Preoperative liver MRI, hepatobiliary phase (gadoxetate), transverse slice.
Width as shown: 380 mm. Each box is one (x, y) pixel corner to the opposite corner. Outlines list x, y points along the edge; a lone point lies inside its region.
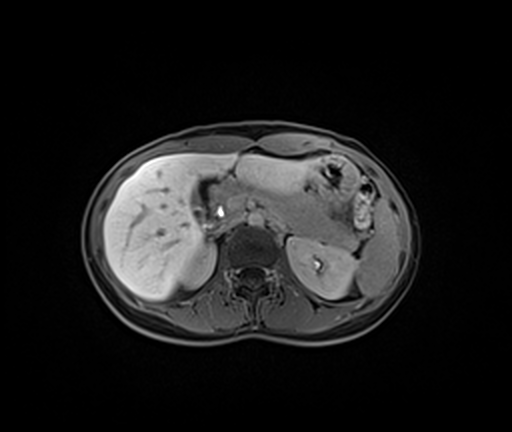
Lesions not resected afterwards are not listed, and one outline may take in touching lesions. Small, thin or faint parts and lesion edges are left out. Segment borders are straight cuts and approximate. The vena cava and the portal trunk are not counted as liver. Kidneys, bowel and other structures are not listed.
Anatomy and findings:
- Liver: outline 178,154 233,154 236,164 246,154 257,154 311,162 311,169 289,191 242,179 235,163 219,175 200,177 191,188 189,207 201,232 201,243 165,297 144,297 114,273 106,255 104,220 120,186 140,166
- Spleen: outline 380,200 387,204 393,214 397,234 397,259 389,279 369,295 362,295 356,285 356,270 362,263 364,246 376,233 374,208
- Right paraspinal musculature: outline 214,292 229,296 229,301 225,302 228,306 234,300 245,302 249,323 239,327 200,329 184,325 168,315 168,310 195,308 202,298
- Left paraspinal musculature: outline 288,288 295,290 308,304 311,304 314,310 337,308 339,315 327,325 315,329 266,327 266,324 262,321 264,304 269,302 270,304 283,306 288,301
No resected lesion lies on this slice.